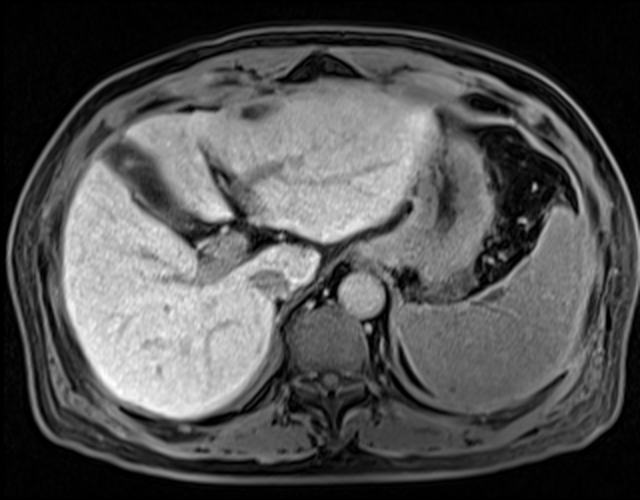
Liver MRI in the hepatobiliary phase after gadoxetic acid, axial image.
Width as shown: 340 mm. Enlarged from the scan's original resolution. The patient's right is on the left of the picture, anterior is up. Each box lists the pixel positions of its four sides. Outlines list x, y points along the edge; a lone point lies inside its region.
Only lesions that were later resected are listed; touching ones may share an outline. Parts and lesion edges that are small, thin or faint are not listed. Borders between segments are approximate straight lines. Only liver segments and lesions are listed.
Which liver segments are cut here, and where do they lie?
Couinaud segment I: (298, 263). Couinaud segment III: (331, 161). Couinaud segment IV: (180, 144). Couinaud segment V: (108, 238). Couinaud segment VI lies at (179, 349). Liver lesion: left=238, top=102, right=279, bottom=123, in Couinaud segment III, 23 mm across on this slice, darker than the surrounding parenchyma.